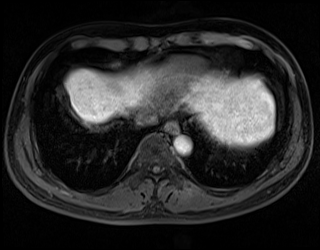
Hepatobiliary-phase MRI of the liver with Gd-EOB-DTPA, transverse slice.
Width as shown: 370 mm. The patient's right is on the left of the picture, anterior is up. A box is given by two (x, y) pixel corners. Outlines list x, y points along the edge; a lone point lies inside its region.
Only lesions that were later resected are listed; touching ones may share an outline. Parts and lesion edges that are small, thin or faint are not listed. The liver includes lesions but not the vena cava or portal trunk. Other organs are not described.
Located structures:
- Liver: outline (81, 69) (106, 76) (126, 75) (135, 71) (145, 70) (154, 74) (154, 79) (151, 87) (139, 101) (136, 102) (136, 104) (126, 108) (123, 111) (116, 112) (104, 120) (96, 122) (86, 120) (77, 112) (71, 102) (70, 95) (65, 85) (69, 75) and outline (208, 75) (228, 82) (235, 82) (247, 78) (257, 78) (260, 80) (267, 90) (273, 105) (273, 123) (269, 134) (247, 143) (232, 143) (221, 140) (214, 135) (204, 124) (199, 113) (194, 110) (186, 100) (191, 82) (196, 78)
This slice passes through no resected lesion.